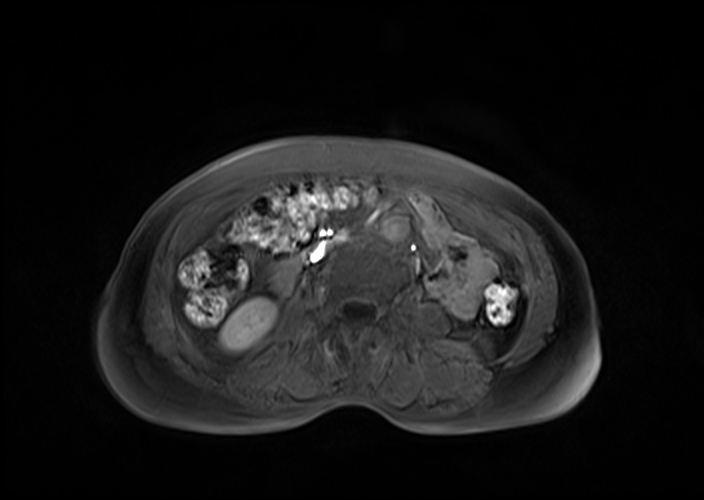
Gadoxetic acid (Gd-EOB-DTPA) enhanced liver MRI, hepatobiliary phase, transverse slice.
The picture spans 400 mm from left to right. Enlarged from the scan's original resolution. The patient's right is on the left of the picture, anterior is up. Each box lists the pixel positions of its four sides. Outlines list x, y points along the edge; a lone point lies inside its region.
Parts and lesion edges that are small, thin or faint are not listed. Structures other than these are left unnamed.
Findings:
- Right paraspinal muscle group: (302, 365)
- Left paraspinal muscle group: (407, 369)